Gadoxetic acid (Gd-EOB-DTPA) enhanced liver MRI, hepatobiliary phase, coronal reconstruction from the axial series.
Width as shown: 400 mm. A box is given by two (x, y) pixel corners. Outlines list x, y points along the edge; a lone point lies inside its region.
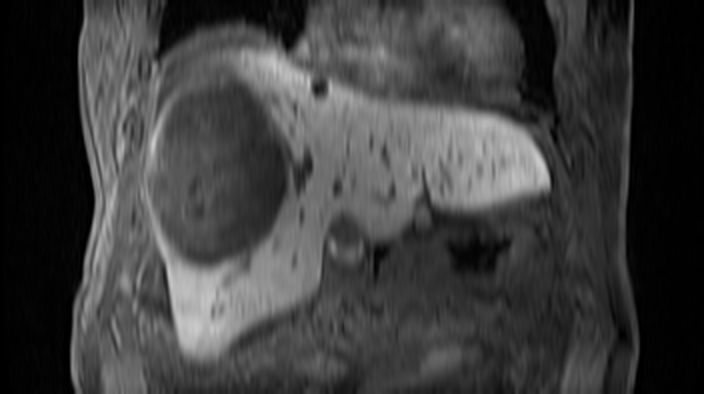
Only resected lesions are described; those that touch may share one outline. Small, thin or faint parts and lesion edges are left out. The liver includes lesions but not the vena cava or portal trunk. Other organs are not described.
The liver occupies outline (199, 25) (258, 25) (301, 74) (342, 80) (363, 99) (452, 105) (522, 123) (539, 143) (549, 189) (500, 208) (433, 208) (422, 172) (415, 201) (428, 214) (407, 214) (396, 233) (331, 221) (316, 294) (274, 319) (259, 319) (226, 356) (183, 356) (142, 180) (158, 100) (167, 98) (166, 81) (178, 72) (166, 50). Hepatic lesion: outline (219, 62) (236, 62) (256, 98) (273, 106) (291, 149) (293, 189) (273, 238) (256, 258) (233, 264) (222, 276) (195, 276) (172, 263) (154, 226) (150, 198) (156, 183) (158, 100) (169, 98) (183, 74) (212, 74), 124 mm across on this slice, hypointense relative to the liver.